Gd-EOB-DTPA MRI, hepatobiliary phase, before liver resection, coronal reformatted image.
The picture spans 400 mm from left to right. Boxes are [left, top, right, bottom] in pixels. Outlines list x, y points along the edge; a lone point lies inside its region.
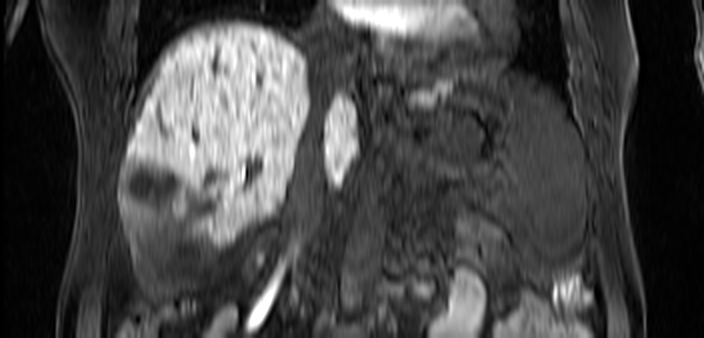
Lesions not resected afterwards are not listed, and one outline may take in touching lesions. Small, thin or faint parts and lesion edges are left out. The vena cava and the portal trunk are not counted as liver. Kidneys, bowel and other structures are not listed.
The liver lies at [120, 26, 313, 300] and [322, 95, 359, 189] and [406, 79, 457, 105]. Spleen: [504, 90, 585, 258]. The focal liver lesion is seen at [124, 158, 183, 216] and [136, 232, 213, 300] and [178, 211, 201, 226] and [186, 195, 199, 205], longest diameter 52 mm here (largest piece), darker than the surrounding parenchyma.